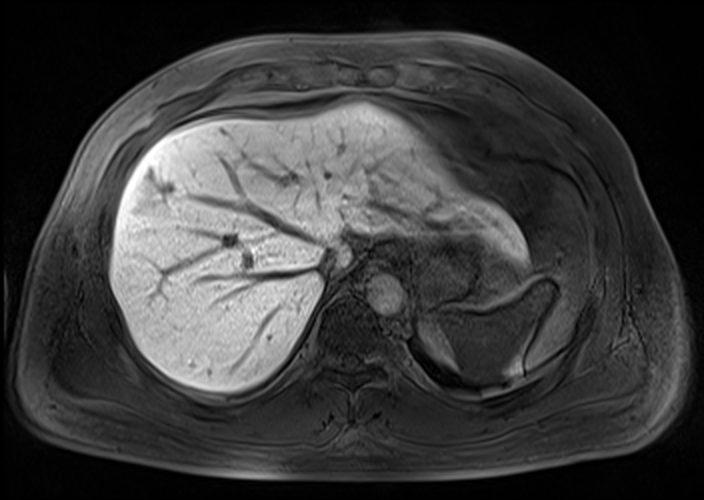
Hepatobiliary-phase MRI of the liver with Gd-EOB-DTPA, transverse slice.
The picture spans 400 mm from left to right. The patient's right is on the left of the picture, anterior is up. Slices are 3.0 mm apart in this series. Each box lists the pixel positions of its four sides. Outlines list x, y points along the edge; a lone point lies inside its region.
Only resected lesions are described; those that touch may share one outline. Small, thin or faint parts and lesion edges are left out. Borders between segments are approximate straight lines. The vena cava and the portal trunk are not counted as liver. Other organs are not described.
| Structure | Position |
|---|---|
| liver | left=110, top=102, right=529, bottom=391 |
| spleen | outline (536, 290) (543, 290) (539, 305) (529, 322) (525, 339) (515, 348) (509, 361) (493, 373) (466, 369) (454, 353) (454, 346) (448, 345) (444, 324) (440, 323) (444, 316) (489, 314) (490, 310) (517, 304) |
| liver lesion | left=134, top=168, right=173, bottom=213; in S8; measuring 27 mm on this slice |